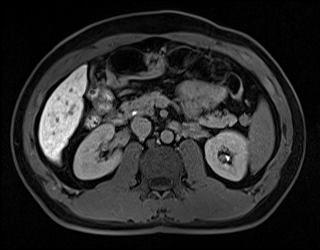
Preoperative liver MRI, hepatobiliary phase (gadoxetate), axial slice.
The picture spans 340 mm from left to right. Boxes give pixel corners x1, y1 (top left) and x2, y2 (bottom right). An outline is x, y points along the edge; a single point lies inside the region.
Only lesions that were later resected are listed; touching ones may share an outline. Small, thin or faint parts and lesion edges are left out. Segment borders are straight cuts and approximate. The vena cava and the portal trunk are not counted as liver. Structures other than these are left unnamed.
The liver lies at outline 81,66 86,67 86,84 81,96 82,108 77,124 61,148 58,159 55,160 46,155 40,143 39,129 41,118 46,103 53,92. Spleen: outline 263,101 267,103 269,108 272,143 269,154 262,164 252,170 250,158 250,129 251,124 253,123 254,112 258,109. Right back muscle group (paraspinal): outline 101,191 135,193 140,202 149,200 155,202 157,206 152,216 140,221 92,217 79,211 75,207 75,200 83,194. The left back muscle group (paraspinal) occupies outline 209,190 233,190 242,192 250,197 250,207 242,213 224,218 193,218 182,221 170,216 166,204 167,201 182,201 189,192.
No lesion that was later resected is cut by this slice.